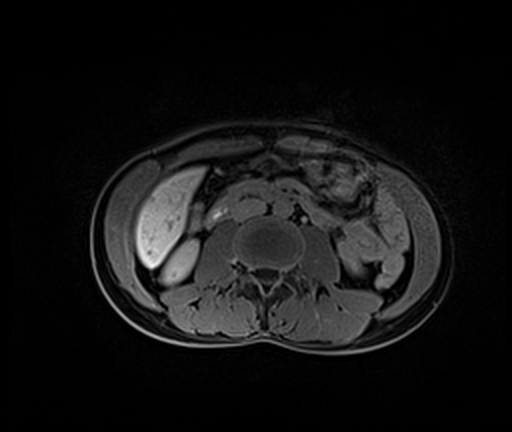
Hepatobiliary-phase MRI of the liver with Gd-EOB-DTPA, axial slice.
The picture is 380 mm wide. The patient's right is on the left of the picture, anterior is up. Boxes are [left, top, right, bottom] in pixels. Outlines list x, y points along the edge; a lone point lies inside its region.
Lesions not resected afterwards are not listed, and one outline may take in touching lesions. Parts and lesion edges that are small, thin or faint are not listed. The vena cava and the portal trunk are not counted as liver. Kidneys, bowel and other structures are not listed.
The liver lies at outline 194,168 201,168 203,173 187,202 181,233 163,259 157,265 148,267 138,253 138,224 142,208 160,184 176,174. The right paraspinal muscle group is seen at outline 208,294 219,294 222,300 228,302 243,298 253,304 259,329 249,335 196,335 180,329 168,317 168,310 172,306 183,304 197,308 198,300. The left paraspinal muscle group is seen at outline 308,296 311,296 318,306 322,302 327,302 337,306 342,312 367,312 369,319 355,337 341,341 310,341 280,333 278,316 284,304 293,302 296,298 305,302.